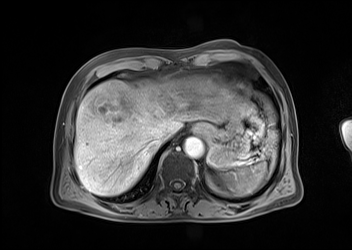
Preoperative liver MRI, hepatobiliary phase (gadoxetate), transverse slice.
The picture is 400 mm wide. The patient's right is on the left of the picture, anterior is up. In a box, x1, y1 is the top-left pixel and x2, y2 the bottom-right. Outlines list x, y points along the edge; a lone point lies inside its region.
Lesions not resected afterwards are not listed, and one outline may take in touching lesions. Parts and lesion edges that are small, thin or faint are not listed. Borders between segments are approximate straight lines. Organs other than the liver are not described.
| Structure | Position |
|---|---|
| Couinaud segment I | outline 172,120 180,121 182,123 182,126 174,133 173,133 172,134 167,134 165,132 164,132 164,131 163,130 164,126 166,124 167,122 171,121 |
| Couinaud segment II | outline 187,79 209,81 228,92 231,97 230,106 224,119 220,121 212,121 208,119 184,121 168,119 160,85 168,81 |
| Couinaud segment IV | outline 111,80 117,80 133,86 144,81 159,85 165,114 168,120 163,128 162,129 156,126 92,90 99,85 |
| Couinaud segment VII | outline 156,140 160,140 160,144 157,149 149,159 146,167 138,178 125,190 112,195 97,194 89,190 81,181 77,171 77,161 |
| Couinaud segment VIII | outline 91,91 161,129 163,131 161,137 159,139 76,161 75,148 77,141 78,111 83,100 |
| lesion | outline 103,93 110,95 127,94 133,100 131,115 127,119 119,122 104,121 94,111 94,99 96,96; in Couinaud segment VIII with extension into Couinaud segment IV; longest diameter 47 mm here |